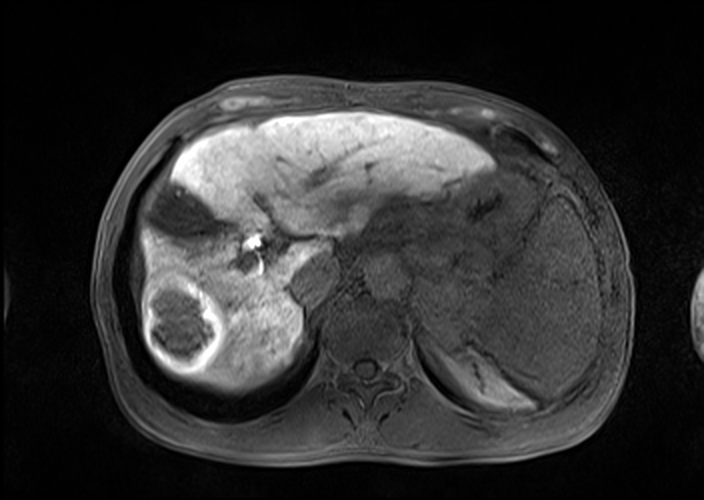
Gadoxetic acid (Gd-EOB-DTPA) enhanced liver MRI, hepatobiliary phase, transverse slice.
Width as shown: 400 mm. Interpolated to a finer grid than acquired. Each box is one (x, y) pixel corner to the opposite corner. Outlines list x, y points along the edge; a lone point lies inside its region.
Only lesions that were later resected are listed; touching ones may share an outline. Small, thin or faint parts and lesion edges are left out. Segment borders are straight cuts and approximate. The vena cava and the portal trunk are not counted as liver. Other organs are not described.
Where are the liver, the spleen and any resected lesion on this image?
The liver is seen at outline 326,112 407,114 475,142 495,167 443,195 392,193 363,229 326,237 333,249 314,253 289,282 303,312 299,351 263,385 228,391 178,377 142,337 142,228 233,230 258,258 314,238 214,215 172,181 176,158 222,130. The spleen is seen at (484, 204) to (601, 389). The liver lesion lies at (140, 266) to (225, 375), lying in S7 and S8, measuring 64 mm on this slice.